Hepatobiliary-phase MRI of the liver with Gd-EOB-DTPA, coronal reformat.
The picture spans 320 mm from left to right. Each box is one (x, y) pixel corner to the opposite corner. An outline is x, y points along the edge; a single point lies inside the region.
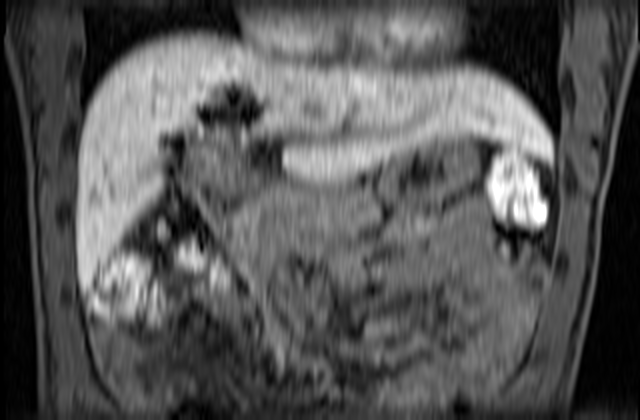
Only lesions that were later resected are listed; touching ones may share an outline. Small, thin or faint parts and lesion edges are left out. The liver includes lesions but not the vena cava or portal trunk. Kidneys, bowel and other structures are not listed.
{"liver": "outline 163,35 218,35 297,70 392,70 395,77 486,70 531,106 553,159 488,132 453,132 385,153 344,181 303,181 284,166 296,134 261,132 260,99 242,83 221,83 195,106 194,125 165,134 161,187 97,260 91,285 81,286 78,176 92,99 117,63", "focal liver lesion": "outline 89,189 97,190 99,201 101,204 100,209 89,209 88,208 88,190; measuring 12 mm on this slice; darker than the surrounding parenchyma"}